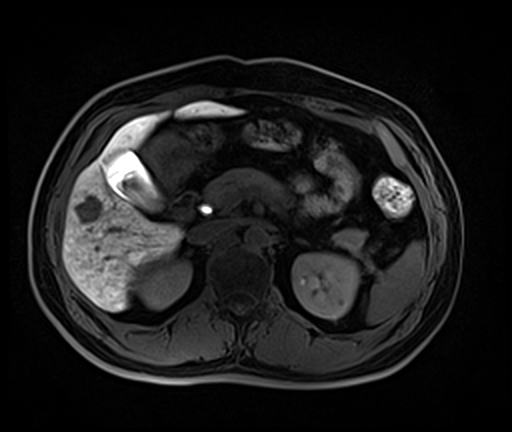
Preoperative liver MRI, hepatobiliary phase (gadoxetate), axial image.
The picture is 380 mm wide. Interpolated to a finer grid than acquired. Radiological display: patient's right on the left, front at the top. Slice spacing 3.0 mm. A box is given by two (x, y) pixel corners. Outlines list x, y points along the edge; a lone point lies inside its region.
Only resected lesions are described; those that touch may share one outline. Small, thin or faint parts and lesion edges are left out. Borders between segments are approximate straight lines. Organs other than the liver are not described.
{"segment III": "outline (204, 100) (217, 102) (241, 111) (235, 115) (188, 115) (187, 117) (178, 115) (180, 108)", "segment IV": "outline (144, 118) (155, 119) (149, 124) (143, 137) (135, 145) (118, 147) (111, 151) (106, 149) (118, 130)", "segment V": "outline (94, 162) (99, 164) (105, 187) (116, 198) (127, 202) (136, 212) (154, 224) (177, 228) (179, 237) (173, 241) (64, 247) (66, 214) (74, 184) (78, 176)", "segment VI": "outline (174, 240) (177, 241) (173, 249) (142, 261) (133, 268) (125, 290) (125, 305) (117, 311) (108, 311) (96, 305) (74, 283) (64, 263) (64, 248)", "hepatic lesion": "(74, 194)-(103, 223); in segment V; measuring 23 mm on this slice; hypointense to the surrounding liver"}